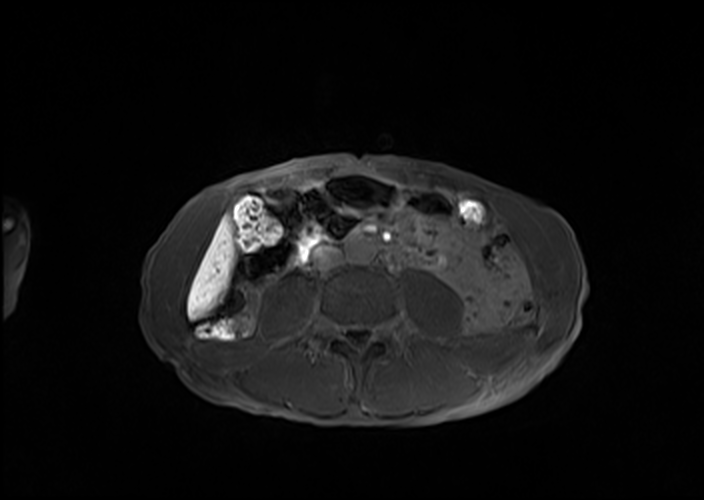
Liver MRI in the hepatobiliary phase after gadoxetic acid, axial image.
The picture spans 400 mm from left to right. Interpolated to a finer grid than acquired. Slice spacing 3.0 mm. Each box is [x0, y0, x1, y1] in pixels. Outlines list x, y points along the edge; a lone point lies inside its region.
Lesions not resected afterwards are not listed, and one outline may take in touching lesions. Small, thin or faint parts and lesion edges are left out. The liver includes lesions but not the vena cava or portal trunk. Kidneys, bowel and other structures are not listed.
Liver: outline 224,218 227,218 225,221 231,234 231,253 233,254 231,273 225,282 225,287 219,294 217,303 207,313 202,313 199,317 190,317 188,315 188,298 190,297 194,274 202,263 208,251 208,246. The right back muscle group (paraspinal) lies at (284, 378). The left back muscle group (paraspinal) lies at outline 412,342 433,346 455,360 475,389 461,399 442,401 417,411 364,411 362,402 372,374 382,366 401,364 411,368 406,352.
No lesion that was later resected is cut by this slice.